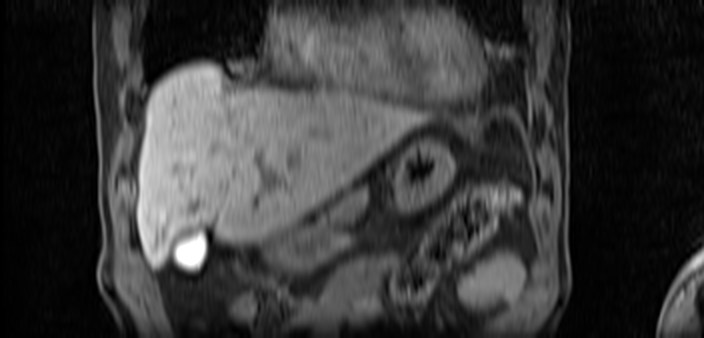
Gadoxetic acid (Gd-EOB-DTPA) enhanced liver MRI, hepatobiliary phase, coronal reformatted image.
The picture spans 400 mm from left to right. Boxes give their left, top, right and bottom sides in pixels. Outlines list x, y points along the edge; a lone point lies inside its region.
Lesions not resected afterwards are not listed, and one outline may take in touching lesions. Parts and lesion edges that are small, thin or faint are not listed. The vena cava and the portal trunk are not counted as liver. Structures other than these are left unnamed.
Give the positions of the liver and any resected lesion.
The liver lies at outline (183, 63) (214, 63) (223, 75) (221, 95) (235, 90) (356, 95) (412, 106) (426, 111) (427, 120) (387, 147) (344, 189) (298, 216) (294, 226) (267, 231) (269, 241) (260, 247) (240, 242) (231, 247) (212, 226) (191, 226) (167, 244) (167, 262) (155, 268) (144, 257) (134, 215) (144, 112) (156, 85).